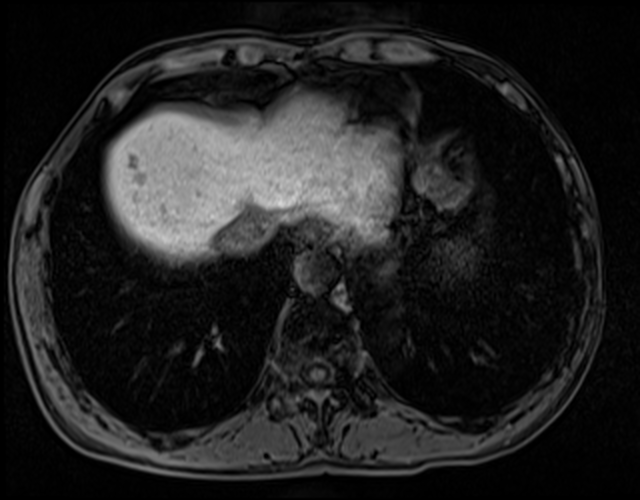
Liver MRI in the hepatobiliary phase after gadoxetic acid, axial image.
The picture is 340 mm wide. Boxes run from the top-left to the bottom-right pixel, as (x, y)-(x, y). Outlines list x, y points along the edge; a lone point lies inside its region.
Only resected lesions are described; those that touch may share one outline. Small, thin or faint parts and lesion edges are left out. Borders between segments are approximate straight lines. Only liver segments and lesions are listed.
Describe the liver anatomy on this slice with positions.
Couinaud segment II is seen at outline (302, 98) (313, 98) (335, 108) (341, 123) (352, 132) (385, 132) (395, 142) (399, 150) (399, 185) (391, 217) (385, 222) (385, 239) (370, 241) (349, 223) (321, 213) (290, 213) (248, 199) (234, 126) (263, 126) (286, 106). Couinaud segment IV lies at outline (158, 112) (179, 112) (233, 126) (249, 203) (231, 219) (118, 143) (128, 128). Couinaud segment VII lies at outline (204, 240) (207, 240) (207, 249) (197, 255) (190, 255) (189, 257) (168, 255) (167, 253) (160, 251) (157, 247) (154, 247) (165, 246) (166, 244) (183, 244) (184, 242) (203, 242). Couinaud segment VIII occupies outline (116, 142) (229, 219) (203, 241) (150, 245) (134, 237) (118, 219) (106, 185) (108, 154).
This slice passes through no resected lesion.